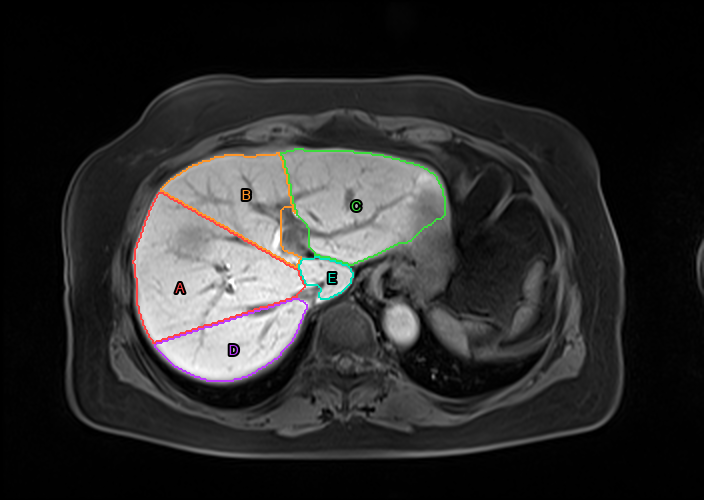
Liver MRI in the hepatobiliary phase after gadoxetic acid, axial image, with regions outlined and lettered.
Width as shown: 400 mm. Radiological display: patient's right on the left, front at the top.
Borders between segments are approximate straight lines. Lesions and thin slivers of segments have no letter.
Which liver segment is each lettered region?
A: segment VIII
B: segment IV
C: segment II
D: segment VII
E: segment I